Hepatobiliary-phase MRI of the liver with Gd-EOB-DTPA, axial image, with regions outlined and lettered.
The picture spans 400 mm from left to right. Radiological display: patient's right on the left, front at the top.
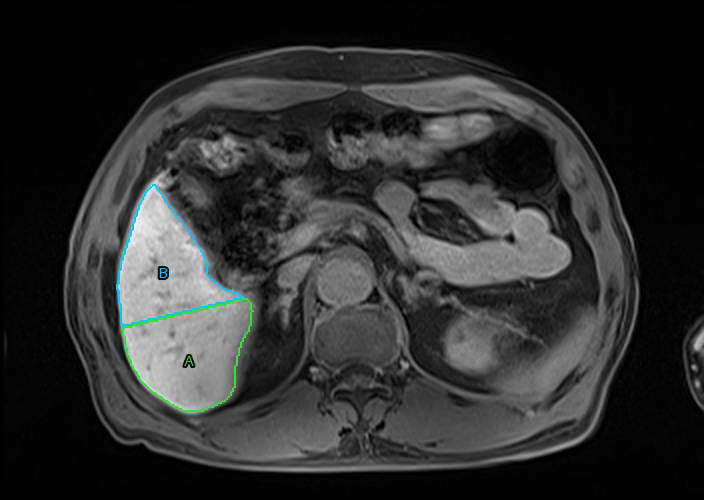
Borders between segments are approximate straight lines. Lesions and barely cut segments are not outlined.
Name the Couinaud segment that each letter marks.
A: Couinaud segment VI
B: Couinaud segment V